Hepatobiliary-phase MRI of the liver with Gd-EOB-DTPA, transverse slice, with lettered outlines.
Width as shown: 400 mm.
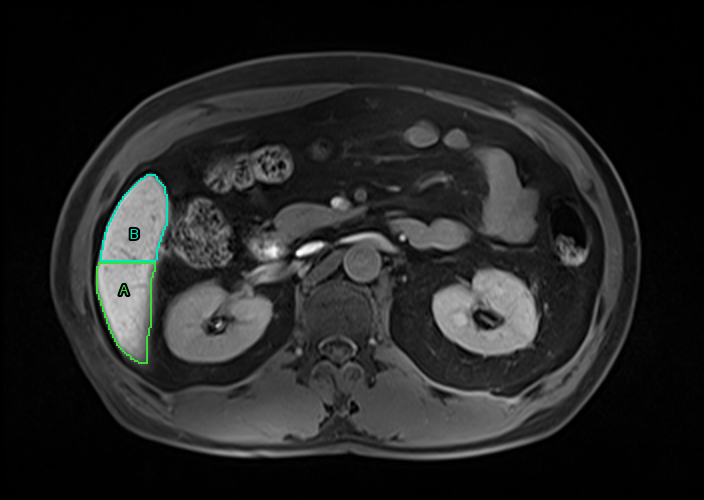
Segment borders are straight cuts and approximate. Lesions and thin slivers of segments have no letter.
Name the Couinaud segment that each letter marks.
A: segment VI
B: segment V